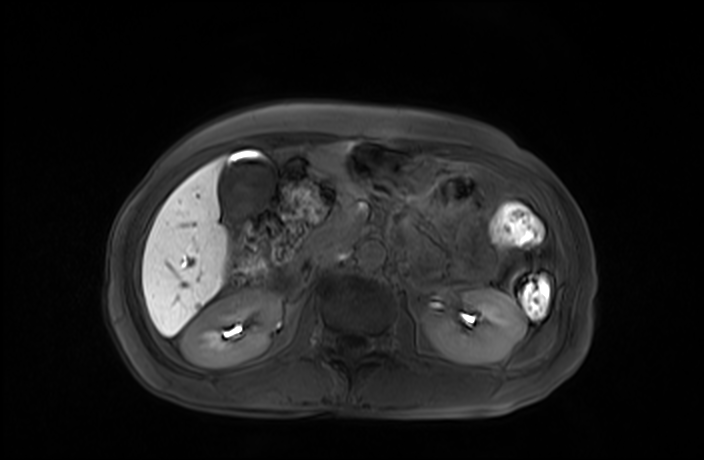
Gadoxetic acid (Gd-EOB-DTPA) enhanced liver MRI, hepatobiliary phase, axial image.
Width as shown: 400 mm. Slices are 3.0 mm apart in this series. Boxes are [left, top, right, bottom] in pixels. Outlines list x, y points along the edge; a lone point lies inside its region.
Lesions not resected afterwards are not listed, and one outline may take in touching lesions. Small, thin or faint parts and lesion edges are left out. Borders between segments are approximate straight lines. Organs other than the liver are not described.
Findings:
- Segment V: outline 206,164 221,172 217,180 217,199 221,208 219,225 227,234 225,271 144,267 144,244 160,208 190,174
- Segment VI: outline 144,268 225,272 225,279 223,287 199,308 179,333 168,337 162,335 150,319 144,299
- Hepatic lesion: outline 188,244 193,244 193,247 197,250 197,253 199,254 199,257 194,257 193,255 188,255 186,253 186,246; located in segment V; measuring 10 mm on this slice